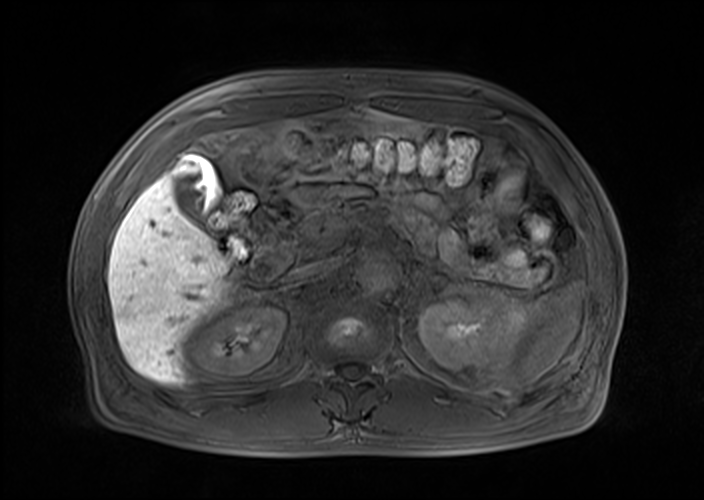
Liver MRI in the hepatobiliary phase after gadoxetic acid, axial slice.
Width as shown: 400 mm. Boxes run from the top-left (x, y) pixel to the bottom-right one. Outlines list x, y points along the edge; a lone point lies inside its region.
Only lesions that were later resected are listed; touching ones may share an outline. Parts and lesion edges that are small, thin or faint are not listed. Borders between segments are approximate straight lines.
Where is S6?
Outline 214,300 219,301 195,320 179,344 181,381 158,381 130,365 118,341 114,322.
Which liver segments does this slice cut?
S5 and S6.
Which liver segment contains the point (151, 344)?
S6.
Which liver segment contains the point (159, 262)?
S5.
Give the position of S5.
Outline 156,182 171,192 179,213 203,232 219,252 225,264 225,289 223,295 213,301 114,321 108,289 108,266 114,238 130,208.